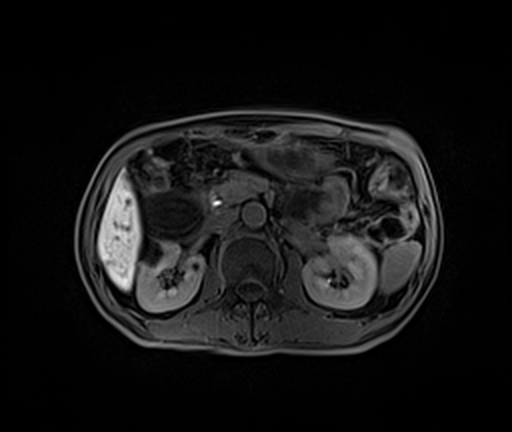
Gd-EOB-DTPA MRI, hepatobiliary phase, before liver resection, axial image.
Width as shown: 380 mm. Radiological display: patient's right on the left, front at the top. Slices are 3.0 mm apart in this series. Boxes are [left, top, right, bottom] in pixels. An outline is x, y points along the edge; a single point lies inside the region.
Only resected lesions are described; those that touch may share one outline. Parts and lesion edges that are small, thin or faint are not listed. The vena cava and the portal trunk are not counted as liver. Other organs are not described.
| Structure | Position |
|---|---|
| liver | [98, 168, 141, 293] |
| spleen | [382, 242, 421, 291] |
| right paraspinal muscle group | [150, 310, 249, 339] |
| left paraspinal muscle group | [256, 310, 361, 341] |
No lesion that was later resected is cut by this slice.